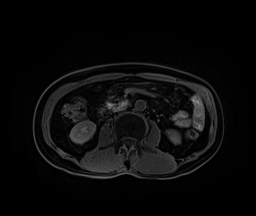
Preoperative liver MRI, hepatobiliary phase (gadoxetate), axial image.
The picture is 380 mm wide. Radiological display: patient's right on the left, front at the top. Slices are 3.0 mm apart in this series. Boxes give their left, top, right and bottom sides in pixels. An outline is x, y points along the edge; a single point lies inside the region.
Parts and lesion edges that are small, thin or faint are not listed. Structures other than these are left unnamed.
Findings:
- Right back muscle group (paraspinal): left=80, top=147, right=123, bottom=172
- Left back muscle group (paraspinal): left=130, top=151, right=175, bottom=172